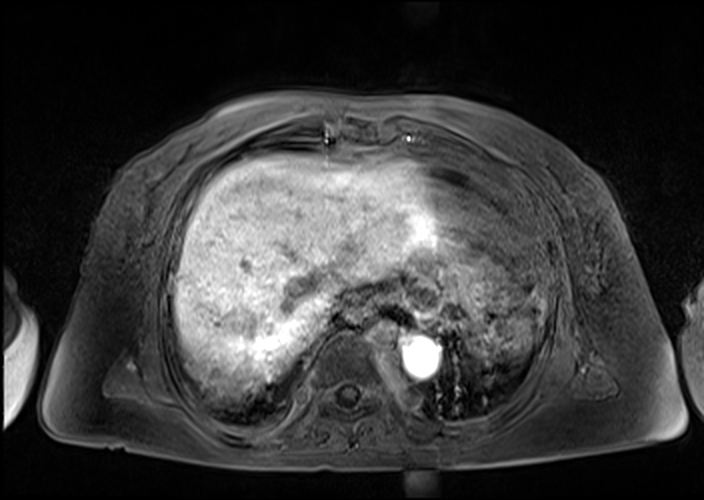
Gd-EOB-DTPA MRI, hepatobiliary phase, before liver resection, axial slice.
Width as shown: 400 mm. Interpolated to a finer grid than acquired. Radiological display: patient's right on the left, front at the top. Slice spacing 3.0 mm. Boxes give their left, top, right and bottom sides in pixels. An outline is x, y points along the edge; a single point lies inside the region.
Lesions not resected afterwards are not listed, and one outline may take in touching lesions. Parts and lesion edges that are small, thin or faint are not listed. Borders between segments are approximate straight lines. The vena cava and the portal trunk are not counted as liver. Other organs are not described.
{"liver": "left=178, top=158, right=437, bottom=399", "hepatic lesion": "left=208, top=360, right=261, bottom=399; lying in S7; longest diameter 32 mm here; hypointense to the surrounding liver"}